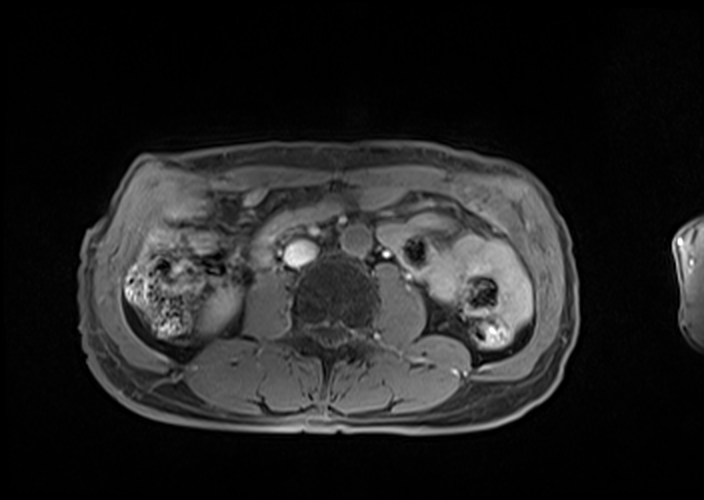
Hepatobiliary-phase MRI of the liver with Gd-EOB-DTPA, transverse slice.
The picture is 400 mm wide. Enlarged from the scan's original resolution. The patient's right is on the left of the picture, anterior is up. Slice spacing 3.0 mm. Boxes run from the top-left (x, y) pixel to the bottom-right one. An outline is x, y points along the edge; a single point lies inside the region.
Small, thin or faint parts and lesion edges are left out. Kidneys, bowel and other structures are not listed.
The right paraspinal muscle group (erector spinae) is seen at (188, 358) to (313, 411). The left paraspinal muscle group (erector spinae) occupies (330, 364) to (455, 413).